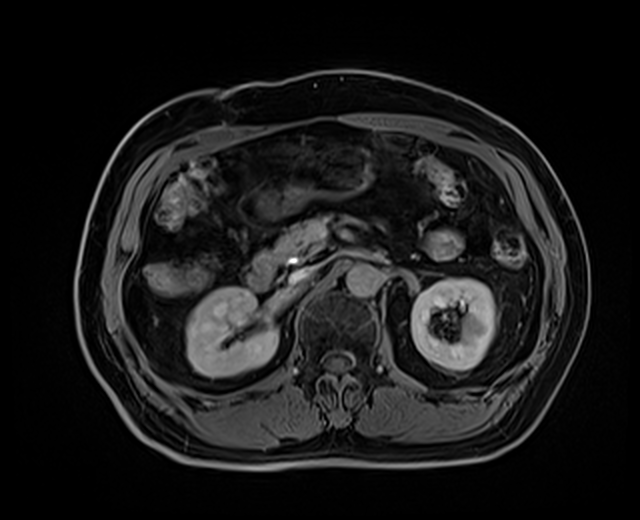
Liver MRI in the hepatobiliary phase after gadoxetic acid, axial slice.
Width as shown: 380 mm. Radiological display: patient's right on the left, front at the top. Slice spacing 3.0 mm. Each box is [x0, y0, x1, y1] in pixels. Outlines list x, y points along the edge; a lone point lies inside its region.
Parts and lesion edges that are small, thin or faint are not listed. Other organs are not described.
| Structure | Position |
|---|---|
| right paraspinal muscle group (erector spinae) | outline 292,386 301,388 310,400 326,390 335,394 335,407 323,414 323,433 305,441 282,437 277,445 252,447 228,443 196,419 198,412 267,402 |
| left paraspinal muscle group (erector spinae) | outline 354,388 363,388 369,394 370,404 374,403 372,394 376,390 405,390 412,398 432,406 481,402 487,408 487,415 475,427 441,439 362,433 356,427 360,414 348,403 348,392 |